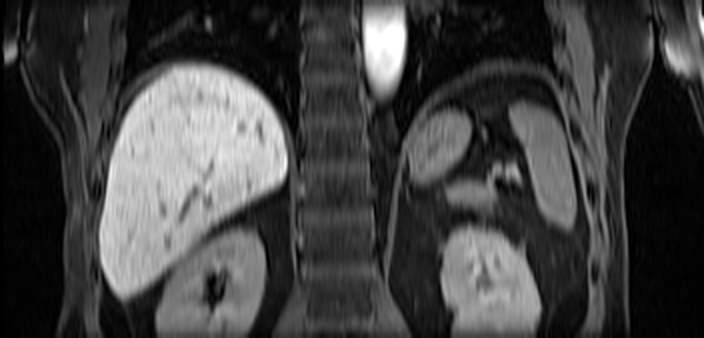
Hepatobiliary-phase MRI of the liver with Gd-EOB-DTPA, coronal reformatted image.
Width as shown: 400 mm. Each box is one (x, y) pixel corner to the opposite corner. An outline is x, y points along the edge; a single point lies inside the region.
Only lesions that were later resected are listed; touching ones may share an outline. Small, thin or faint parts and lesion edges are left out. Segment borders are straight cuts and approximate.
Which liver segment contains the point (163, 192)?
Couinaud segment VI.
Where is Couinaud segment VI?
Outline 117,137 283,137 285,178 256,200 239,205 230,216 220,216 149,289 141,289 130,300 119,300 106,283 98,257 98,228.
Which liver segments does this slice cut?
Couinaud segments VI and VII.
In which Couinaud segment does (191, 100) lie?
Couinaud segment VII.